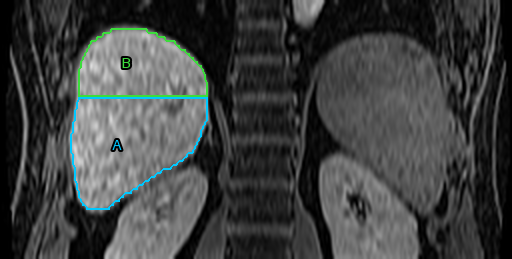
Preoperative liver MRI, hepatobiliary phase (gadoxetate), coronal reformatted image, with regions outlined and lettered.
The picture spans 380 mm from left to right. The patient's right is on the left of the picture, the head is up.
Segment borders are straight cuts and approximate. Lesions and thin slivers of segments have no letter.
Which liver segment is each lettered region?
A: segment VI
B: segment VII